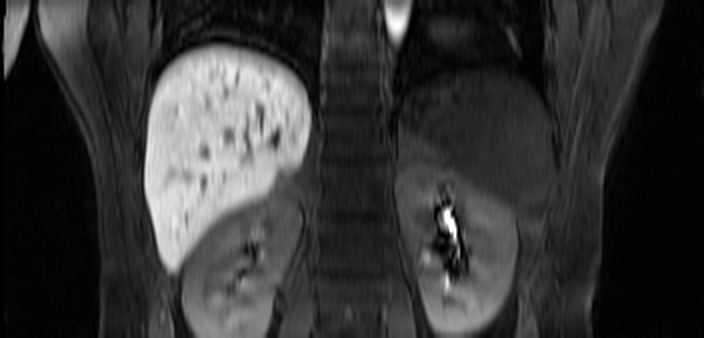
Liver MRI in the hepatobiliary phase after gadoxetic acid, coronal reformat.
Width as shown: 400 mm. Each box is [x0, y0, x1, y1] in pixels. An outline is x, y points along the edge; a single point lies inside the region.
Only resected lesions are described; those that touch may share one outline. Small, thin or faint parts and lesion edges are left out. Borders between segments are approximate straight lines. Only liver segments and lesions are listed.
Located structures:
- S6: outline 147,153 302,153 303,157 300,168 273,186 273,194 268,200 237,205 226,216 218,216 195,244 193,252 183,260 177,273 167,274 160,262 156,233 144,194
- S7: [144, 42, 311, 153]